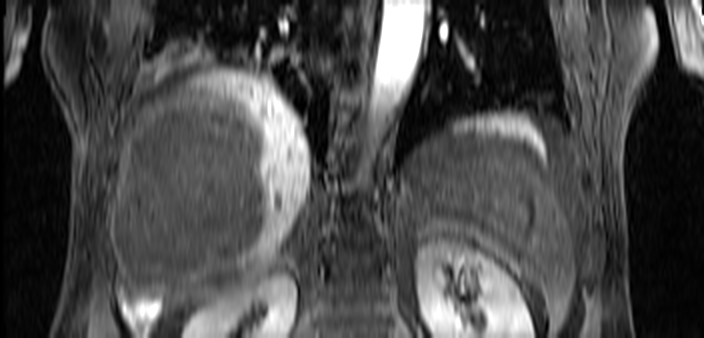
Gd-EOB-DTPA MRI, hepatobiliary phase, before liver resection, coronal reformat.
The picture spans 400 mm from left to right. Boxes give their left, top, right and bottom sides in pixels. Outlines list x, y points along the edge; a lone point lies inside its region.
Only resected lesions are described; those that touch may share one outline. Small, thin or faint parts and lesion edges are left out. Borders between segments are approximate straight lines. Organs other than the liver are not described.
Segment 2 is seen at (489, 123). Segment 5 lies at (174, 237). Segment 6 lies at (270, 206). Segment 7: (275, 148). Segment 8 lies at (195, 131). The liver lesion lies at left=114, top=100, right=271, bottom=337, in segment 5, extending into segment 8, longest diameter 148 mm here, hypointense to the surrounding liver.